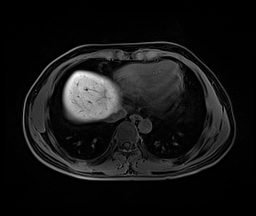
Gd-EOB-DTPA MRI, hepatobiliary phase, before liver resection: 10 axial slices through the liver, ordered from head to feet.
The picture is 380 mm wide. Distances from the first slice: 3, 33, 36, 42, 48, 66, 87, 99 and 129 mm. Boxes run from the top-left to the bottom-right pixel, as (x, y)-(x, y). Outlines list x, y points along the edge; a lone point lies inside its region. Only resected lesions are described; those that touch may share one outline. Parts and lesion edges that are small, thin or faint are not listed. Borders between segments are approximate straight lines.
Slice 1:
Shows S2, S4, S7 and S8.
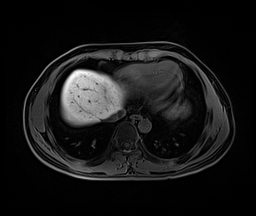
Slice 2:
Shows S2, S4, S7 and S8.
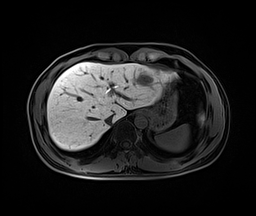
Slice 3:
Shows S1, S2, S4, S7 and S8. Focal liver lesion 1 at (137, 75)-(153, 85), located in S2, measuring 26 mm on this slice, hypointense relative to the liver. Focal liver lesion 2 at (155, 70)-(159, 75), in S2, longest diameter 9 mm here, hypointense to the surrounding liver.
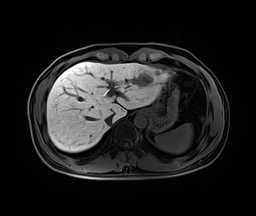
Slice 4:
Shows S1, S2, S4, S7 and S8. Focal liver lesion 1 at (132, 74)-(153, 86), lying in S2, longest diameter 33 mm here, darker than the surrounding parenchyma. Focal liver lesion 2 at (155, 71)-(159, 75), lying in S2, longest diameter 8 mm here, darker than the surrounding parenchyma. Focal liver lesion 3 at (168, 71)-(171, 74), lying in S2, longest diameter 6 mm here, darker than the surrounding parenchyma.
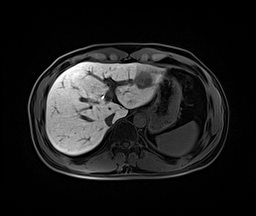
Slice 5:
Shows S1, S3, S4, S7 and S8. Focal liver lesion 1 at (135, 72)-(152, 89), in S3, measuring 28 mm on this slice, hypointense relative to the liver.
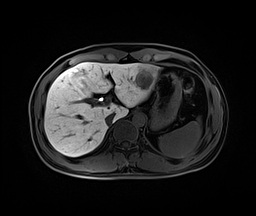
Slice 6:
Shows S1, S3, S4, S7 and S8. Focal liver lesion 1 at (135, 71)-(153, 89), lying in S3, longest diameter 30 mm here, darker than the surrounding parenchyma.
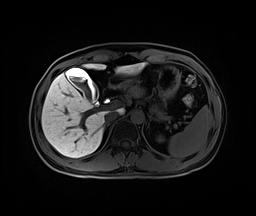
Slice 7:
Shows S1, S3, S4, S5 and S6.
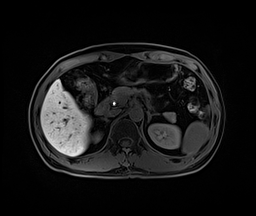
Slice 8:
Shows S5 and S6.
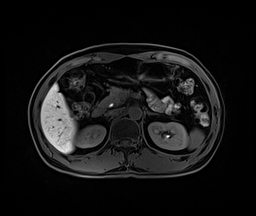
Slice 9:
Shows S5 and S6.
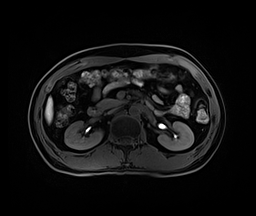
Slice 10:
Shows the liver.
Overall: focal liver lesion 1 in S3, extending into S2, up to 33 mm across; focal liver lesion 2 in S2, extending into S3, up to 9 mm across; focal liver lesion 3 in S2, up to 6 mm across; later resected.